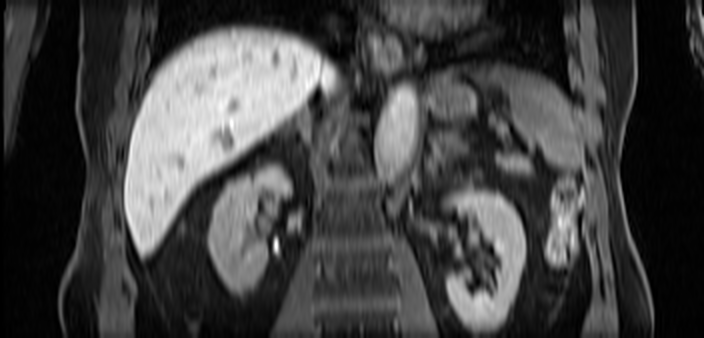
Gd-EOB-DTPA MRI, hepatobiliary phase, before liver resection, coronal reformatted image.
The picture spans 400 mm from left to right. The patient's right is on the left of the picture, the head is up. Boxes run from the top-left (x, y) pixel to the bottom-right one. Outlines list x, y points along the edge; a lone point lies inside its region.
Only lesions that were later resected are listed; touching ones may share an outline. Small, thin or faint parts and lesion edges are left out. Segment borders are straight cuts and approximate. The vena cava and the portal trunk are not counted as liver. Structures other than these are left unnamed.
Liver: outline 221,26 258,26 261,32 302,37 317,54 319,72 305,104 284,126 275,126 241,157 197,180 197,188 179,207 169,230 153,252 141,258 124,209 124,175 136,117 158,70 176,48 205,32 218,32 and point (328, 86). The spleen is seen at outline 495,74 536,74 559,91 565,101 569,125 573,128 578,163 546,162 542,143 520,125 510,91 494,77.